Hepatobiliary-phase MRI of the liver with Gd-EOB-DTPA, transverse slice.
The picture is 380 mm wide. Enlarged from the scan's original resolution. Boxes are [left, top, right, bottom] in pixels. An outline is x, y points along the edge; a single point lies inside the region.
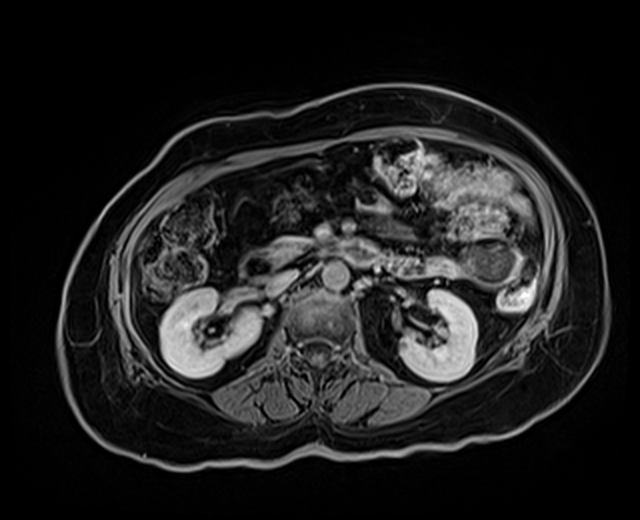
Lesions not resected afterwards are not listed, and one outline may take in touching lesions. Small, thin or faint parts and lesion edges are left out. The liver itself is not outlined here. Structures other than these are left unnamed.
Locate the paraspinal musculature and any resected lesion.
The right paraspinal musculature occupies [212, 378, 309, 423]. The left paraspinal musculature is seen at [324, 378, 429, 425].